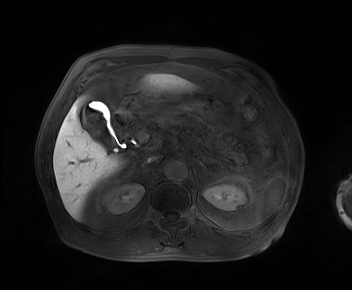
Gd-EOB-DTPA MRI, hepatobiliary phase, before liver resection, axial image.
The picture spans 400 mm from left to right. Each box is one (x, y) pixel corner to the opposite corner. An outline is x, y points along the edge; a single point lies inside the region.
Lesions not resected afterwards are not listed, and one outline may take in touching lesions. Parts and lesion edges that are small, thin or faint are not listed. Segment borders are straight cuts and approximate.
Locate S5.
Outline 78,98 79,98 79,104 76,115 80,125 99,144 105,148 108,154 116,153 126,156 127,160 122,166 61,170 54,169 53,155 60,127.
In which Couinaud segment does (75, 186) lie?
S6.
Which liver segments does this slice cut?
S3, S5 and S6.